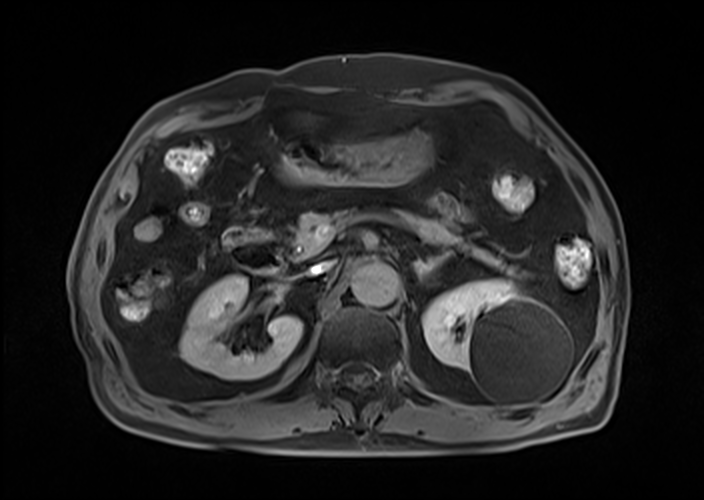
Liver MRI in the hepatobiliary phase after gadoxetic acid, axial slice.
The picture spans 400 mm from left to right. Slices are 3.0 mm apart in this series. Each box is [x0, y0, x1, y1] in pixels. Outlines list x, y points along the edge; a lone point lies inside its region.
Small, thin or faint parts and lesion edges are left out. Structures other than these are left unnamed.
The right back muscle group (paraspinal) is seen at outline 304,396 311,396 324,412 336,400 343,400 355,421 349,427 336,421 327,431 300,431 296,427 291,437 244,437 210,431 200,419 204,410 267,412 284,404 301,404. The left back muscle group (paraspinal) occupies outline 402,394 450,418 533,421 511,433 469,441 378,431 384,421 381,413 371,429 362,427 360,412 368,404 391,414 390,400.